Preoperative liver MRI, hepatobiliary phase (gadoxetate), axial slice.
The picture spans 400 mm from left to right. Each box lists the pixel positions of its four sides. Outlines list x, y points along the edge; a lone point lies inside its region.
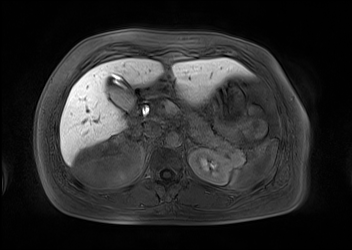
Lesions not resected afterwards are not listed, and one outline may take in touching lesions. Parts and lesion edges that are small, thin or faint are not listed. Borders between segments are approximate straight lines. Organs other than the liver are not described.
Segment III: (195, 81). Segment IV is seen at (134, 71). Segment V lies at (86, 95). Segment VI: (103, 163). The lesion is seen at left=72, top=134, right=141, bottom=189, lying in segment VI, longest diameter 82 mm here, darker than the surrounding parenchyma.